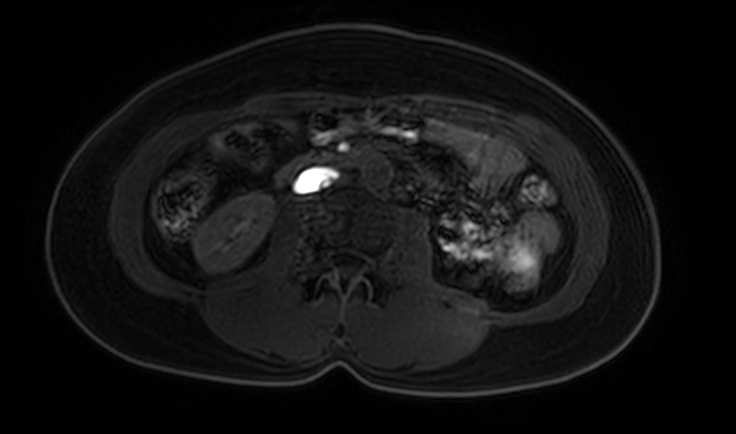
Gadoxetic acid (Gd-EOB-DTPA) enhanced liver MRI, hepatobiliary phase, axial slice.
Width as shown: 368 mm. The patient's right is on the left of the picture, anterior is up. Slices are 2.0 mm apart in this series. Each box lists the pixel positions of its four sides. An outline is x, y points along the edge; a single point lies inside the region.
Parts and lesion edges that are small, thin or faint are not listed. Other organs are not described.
Right back muscle group (paraspinal): outline (276, 270) (283, 270) (287, 283) (308, 302) (314, 296) (331, 294) (337, 304) (337, 331) (311, 359) (286, 359) (249, 347) (236, 349) (216, 335) (204, 319) (204, 308) (210, 298) (251, 288). Left back muscle group (paraspinal): outline (400, 286) (419, 286) (450, 310) (483, 318) (487, 331) (481, 345) (461, 361) (437, 369) (416, 369) (409, 363) (386, 367) (364, 361) (348, 333) (346, 308) (354, 296) (363, 298) (366, 304) (383, 306).